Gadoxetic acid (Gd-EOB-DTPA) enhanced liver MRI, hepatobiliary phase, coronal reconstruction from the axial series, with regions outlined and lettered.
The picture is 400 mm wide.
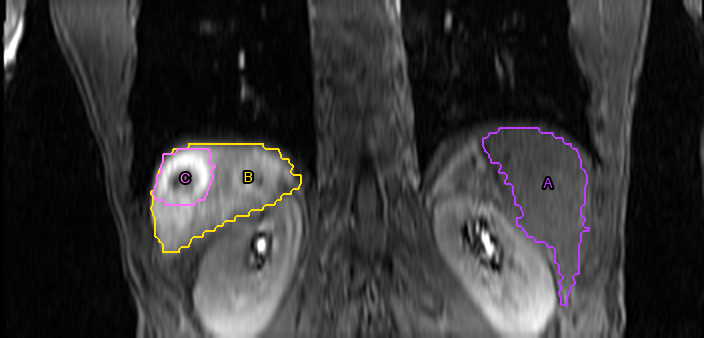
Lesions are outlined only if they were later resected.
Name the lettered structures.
A: spleen
B: liver
C: lesion (later resected)